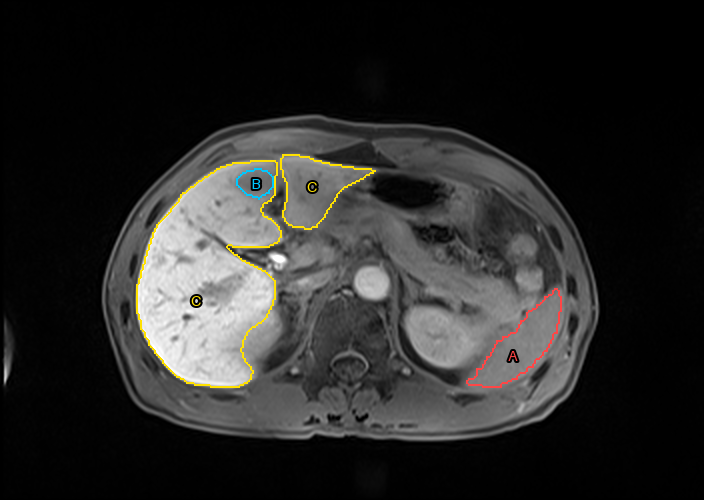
Preoperative liver MRI, hepatobiliary phase (gadoxetate), axial slice, with regions outlined and lettered.
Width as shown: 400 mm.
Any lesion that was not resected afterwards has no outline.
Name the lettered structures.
A: spleen
B: lesion (later resected)
C: liver